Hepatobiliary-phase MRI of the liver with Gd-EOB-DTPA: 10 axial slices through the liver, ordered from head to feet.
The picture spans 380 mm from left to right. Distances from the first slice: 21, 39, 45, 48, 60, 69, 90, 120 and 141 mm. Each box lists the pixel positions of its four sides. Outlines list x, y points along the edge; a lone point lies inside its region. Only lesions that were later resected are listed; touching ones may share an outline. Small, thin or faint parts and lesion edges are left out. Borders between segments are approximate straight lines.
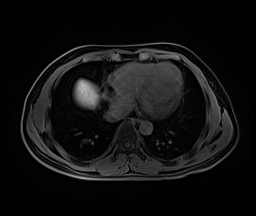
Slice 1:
Cuts S4 and S8.
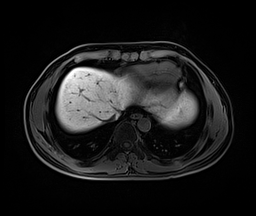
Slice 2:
Cuts S2, S4, S7 and S8.
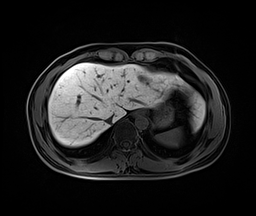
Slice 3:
Cuts S1, S2, S4, S7 and S8. Hepatic lesion 1 at left=137, top=75, right=152, bottom=84, lying in S2, longest diameter 24 mm here, hypointense relative to the liver.
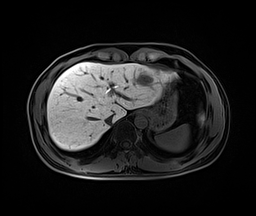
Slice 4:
Cuts S1, S2, S4, S7 and S8. Hepatic lesion 1 at left=137, top=75, right=153, bottom=85, lying in S2, longest diameter 26 mm here, hypointense relative to the liver. Hepatic lesion 2 at left=155, top=70, right=159, bottom=75, lying in S2, longest diameter 9 mm here, hypointense relative to the liver.
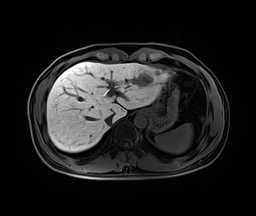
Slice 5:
Cuts S1, S2, S4, S7 and S8. Hepatic lesion 1 at left=132, top=74, right=153, bottom=86, lying in S2, longest diameter 33 mm here, darker than the surrounding parenchyma. Hepatic lesion 2 at left=155, top=71, right=159, bottom=75, in S2, longest diameter 8 mm here, hypointense to the surrounding liver. Hepatic lesion 3 at left=168, top=71, right=171, bottom=74, lying in S2, longest diameter 6 mm here, hypointense to the surrounding liver.
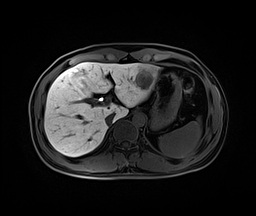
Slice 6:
Cuts S1, S3, S4, S7 and S8. Hepatic lesion 1 at left=135, top=71, right=153, bottom=89, located in S3, measuring 30 mm on this slice, darker than the surrounding parenchyma.
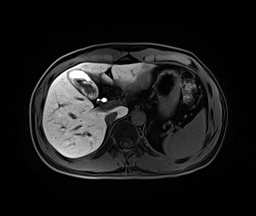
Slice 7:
Cuts the liver. Hepatic lesion 1 at left=134, top=71, right=149, bottom=88, longest diameter 28 mm here, hypointense to the surrounding liver.
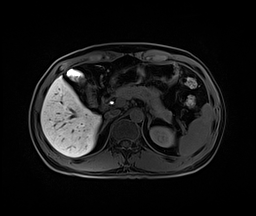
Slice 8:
Cuts S5 and S6.
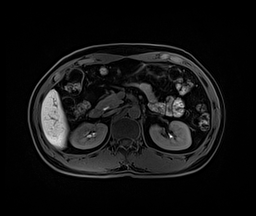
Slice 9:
Cuts S5 and S6.
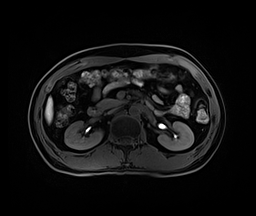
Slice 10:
Cuts the liver.
Impression: hepatic lesion 1 in S3 with extension into S2, up to 33 mm across; hepatic lesion 2 in S2, partly also S3, up to 9 mm across; hepatic lesion 3 in S2, up to 6 mm across; later resected.